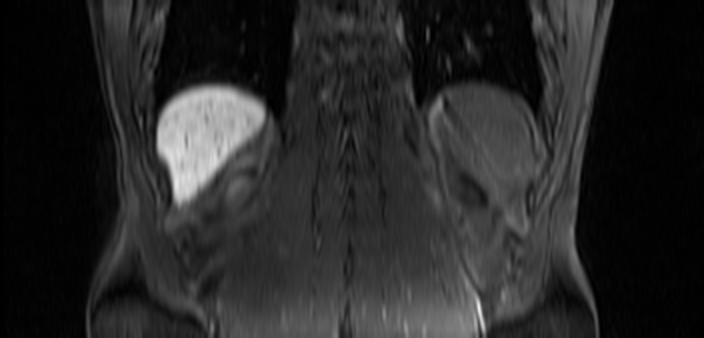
Liver MRI in the hepatobiliary phase after gadoxetic acid, coronal reformat.
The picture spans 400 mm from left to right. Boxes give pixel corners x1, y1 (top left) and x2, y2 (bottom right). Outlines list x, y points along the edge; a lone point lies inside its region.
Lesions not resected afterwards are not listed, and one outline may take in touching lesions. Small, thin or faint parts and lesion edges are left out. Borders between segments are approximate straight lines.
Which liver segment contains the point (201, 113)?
Segment VII.
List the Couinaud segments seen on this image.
Segments VI and VII.